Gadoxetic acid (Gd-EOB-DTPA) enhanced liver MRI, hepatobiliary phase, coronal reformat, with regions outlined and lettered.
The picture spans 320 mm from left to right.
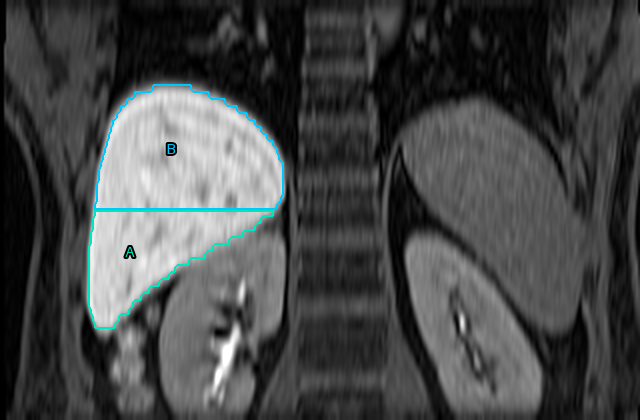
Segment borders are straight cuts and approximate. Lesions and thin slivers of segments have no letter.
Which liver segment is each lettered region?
A: Couinaud segment VI
B: Couinaud segment VII